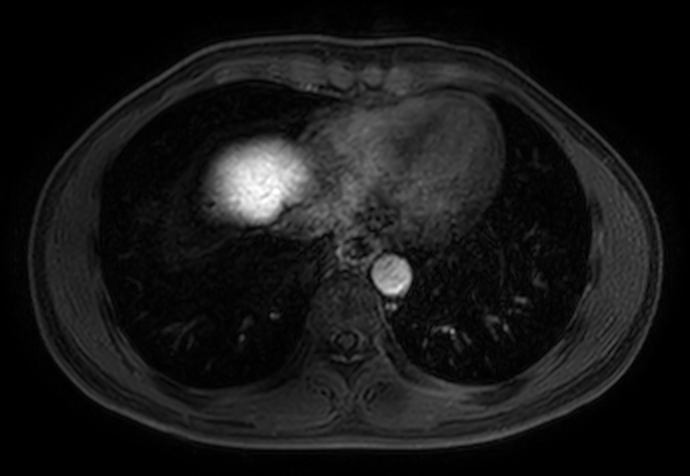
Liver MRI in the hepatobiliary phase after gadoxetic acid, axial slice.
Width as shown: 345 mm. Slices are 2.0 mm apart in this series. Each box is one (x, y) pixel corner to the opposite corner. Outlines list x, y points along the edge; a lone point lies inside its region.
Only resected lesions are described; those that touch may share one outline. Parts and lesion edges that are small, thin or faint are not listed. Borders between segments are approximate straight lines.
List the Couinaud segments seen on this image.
S4 and S8.
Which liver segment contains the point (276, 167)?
S4.
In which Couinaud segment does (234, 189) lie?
S8.